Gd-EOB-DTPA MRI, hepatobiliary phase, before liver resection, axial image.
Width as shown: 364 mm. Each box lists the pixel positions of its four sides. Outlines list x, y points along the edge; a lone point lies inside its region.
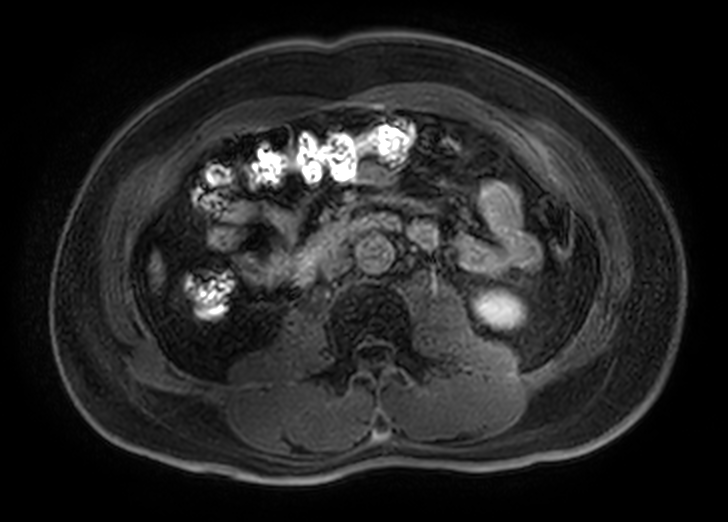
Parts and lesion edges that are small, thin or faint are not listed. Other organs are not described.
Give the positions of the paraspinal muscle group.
Right paraspinal muscle group: left=228, top=388, right=371, bottom=455. Left paraspinal muscle group: left=382, top=372, right=525, bottom=441.